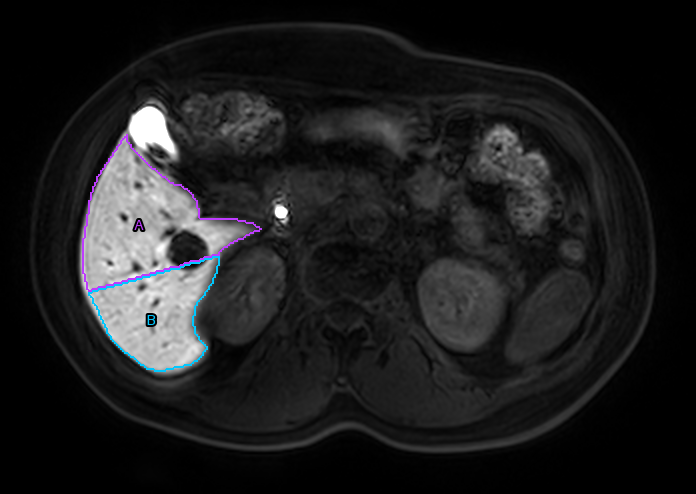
Liver MRI in the hepatobiliary phase after gadoxetic acid, axial slice, with regions outlined and lettered.
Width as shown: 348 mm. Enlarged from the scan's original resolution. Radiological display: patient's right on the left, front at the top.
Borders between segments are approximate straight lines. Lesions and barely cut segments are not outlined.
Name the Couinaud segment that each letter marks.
A: S5
B: S6